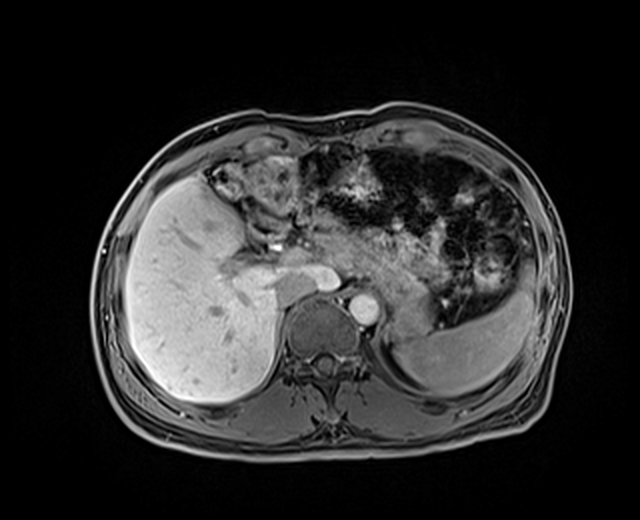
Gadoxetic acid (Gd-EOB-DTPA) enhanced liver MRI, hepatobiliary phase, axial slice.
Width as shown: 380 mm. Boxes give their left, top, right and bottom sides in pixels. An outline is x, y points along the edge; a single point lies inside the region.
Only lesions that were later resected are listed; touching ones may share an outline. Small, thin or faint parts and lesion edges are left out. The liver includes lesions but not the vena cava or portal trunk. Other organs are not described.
The liver is seen at box left=126, top=174, right=285, bottom=403 and point (328, 281). The spleen occupies outline (528, 266) (533, 268) (529, 325) (515, 351) (497, 371) (459, 391) (438, 391) (416, 381) (402, 367) (402, 362) (396, 357) (398, 342) (433, 338) (434, 334) (453, 332) (465, 328) (466, 324) (489, 318) (520, 291).
No lesion that was later resected is cut by this slice.